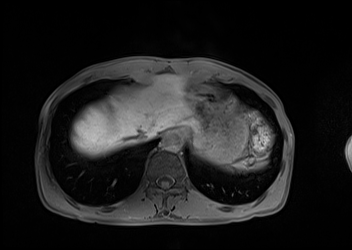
Hepatobiliary-phase MRI of the liver with Gd-EOB-DTPA, axial image.
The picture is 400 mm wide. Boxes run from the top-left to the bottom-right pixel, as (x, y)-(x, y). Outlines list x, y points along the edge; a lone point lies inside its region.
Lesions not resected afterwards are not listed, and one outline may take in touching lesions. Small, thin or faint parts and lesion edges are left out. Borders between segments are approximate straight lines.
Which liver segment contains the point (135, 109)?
Segment IV.
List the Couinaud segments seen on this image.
Segments I, II, IV, VII and VIII.
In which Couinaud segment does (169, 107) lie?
Segment II.
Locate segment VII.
Outline (125, 141) (127, 141) (127, 142) (104, 153) (96, 155) (91, 155) (82, 151).
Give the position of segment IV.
Outline (147, 87) (150, 103) (150, 125) (149, 129) (146, 131) (141, 129) (137, 130) (106, 106) (113, 98) (126, 97).